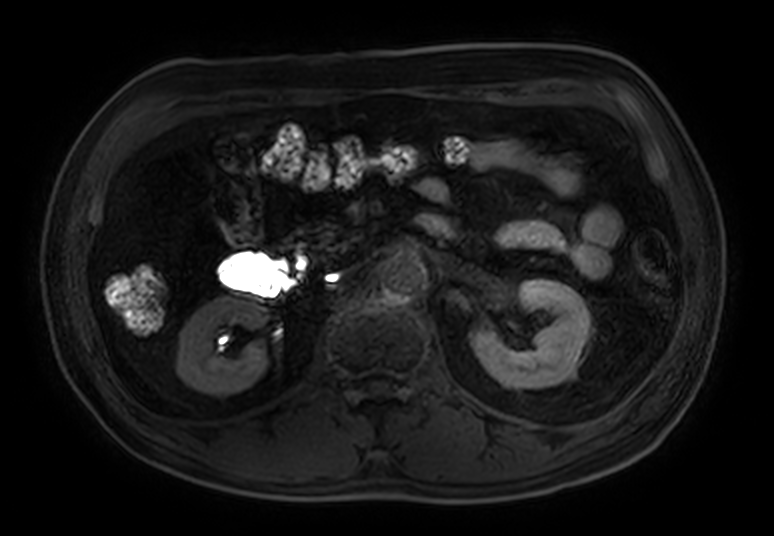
Gd-EOB-DTPA MRI, hepatobiliary phase, before liver resection, transverse slice.
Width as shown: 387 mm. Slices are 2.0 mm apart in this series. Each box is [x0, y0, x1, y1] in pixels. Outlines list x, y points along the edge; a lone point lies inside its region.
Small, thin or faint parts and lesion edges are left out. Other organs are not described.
Right paraspinal muscle group (erector spinae): [210, 390, 371, 477]. The left paraspinal muscle group (erector spinae) occupies [386, 392, 553, 479].